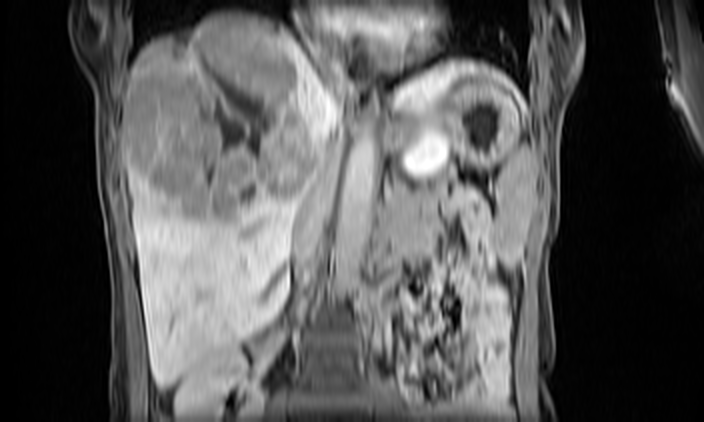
Liver MRI in the hepatobiliary phase after gadoxetic acid, coronal reformatted image.
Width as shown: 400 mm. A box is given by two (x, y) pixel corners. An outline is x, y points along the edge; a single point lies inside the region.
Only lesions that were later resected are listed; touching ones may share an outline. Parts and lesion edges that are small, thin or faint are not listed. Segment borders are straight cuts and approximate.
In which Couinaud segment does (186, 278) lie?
Segment 6.
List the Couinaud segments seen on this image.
Segments 2, 5, 6, 7 and 8.
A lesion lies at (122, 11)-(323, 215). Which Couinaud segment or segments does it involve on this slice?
Segments 7 and 8.
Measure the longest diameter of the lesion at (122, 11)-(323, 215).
About 136 mm.
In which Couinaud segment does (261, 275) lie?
Segment 5.
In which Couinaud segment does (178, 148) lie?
Segment 7.
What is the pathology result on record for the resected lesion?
Hepatocellular carcinoma.